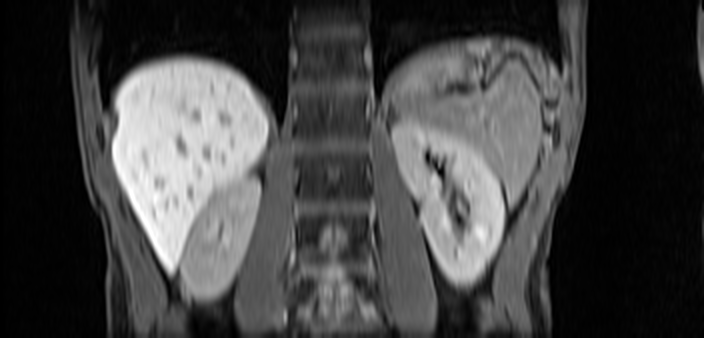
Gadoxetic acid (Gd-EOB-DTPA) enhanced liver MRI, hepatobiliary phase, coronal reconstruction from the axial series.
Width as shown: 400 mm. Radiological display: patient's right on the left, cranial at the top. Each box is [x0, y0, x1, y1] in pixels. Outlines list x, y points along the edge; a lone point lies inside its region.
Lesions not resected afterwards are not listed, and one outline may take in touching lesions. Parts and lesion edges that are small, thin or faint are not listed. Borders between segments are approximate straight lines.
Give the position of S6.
Outline 120,121 267,122 261,151 251,167 245,170 243,178 232,179 230,184 215,189 193,217 174,268 167,268 158,257 112,157 112,143.
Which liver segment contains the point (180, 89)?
S7.
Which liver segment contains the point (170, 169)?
S6.
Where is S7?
Outline 165,58 204,58 207,63 224,63 249,85 265,120 120,120 116,101 124,80 135,69 142,69 145,63 162,63.
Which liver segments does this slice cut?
S6 and S7.